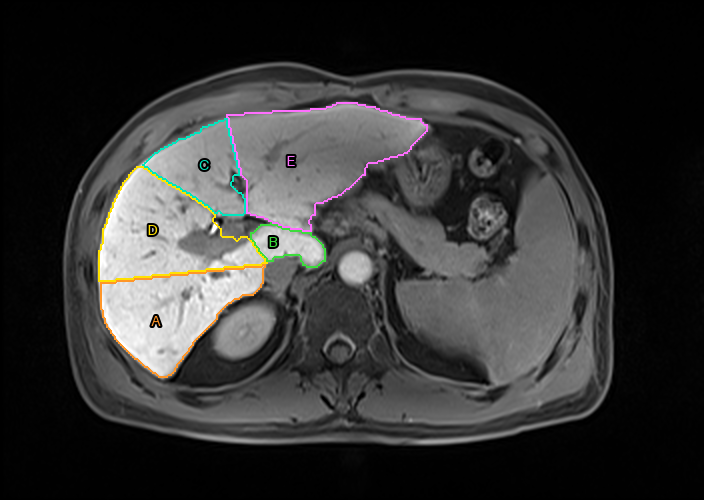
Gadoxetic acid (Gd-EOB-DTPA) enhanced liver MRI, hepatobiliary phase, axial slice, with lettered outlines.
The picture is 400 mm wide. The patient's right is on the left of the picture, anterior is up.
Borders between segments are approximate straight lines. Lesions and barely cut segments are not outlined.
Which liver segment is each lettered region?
A: segment VI
B: segment I
C: segment IV
D: segment V
E: segment III